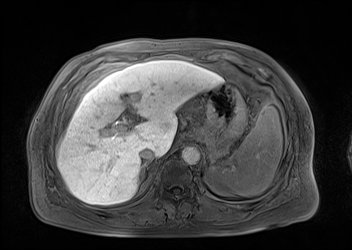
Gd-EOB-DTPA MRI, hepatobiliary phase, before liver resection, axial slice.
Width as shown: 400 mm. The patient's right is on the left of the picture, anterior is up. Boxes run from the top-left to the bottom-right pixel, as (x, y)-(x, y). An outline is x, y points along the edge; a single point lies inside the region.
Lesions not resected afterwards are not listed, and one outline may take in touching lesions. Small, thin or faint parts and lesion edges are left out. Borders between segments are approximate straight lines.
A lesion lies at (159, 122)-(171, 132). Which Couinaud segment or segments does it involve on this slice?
S1.
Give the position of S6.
Outline (61, 142) (138, 155) (140, 160) (139, 174) (137, 189) (133, 196) (112, 205) (90, 204) (78, 198) (69, 189) (57, 164) (58, 150).
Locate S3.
Outline (158, 60) (179, 60) (191, 63) (221, 75) (224, 81) (215, 87) (203, 90) (193, 95) (190, 99) (182, 103) (173, 113) (160, 113) (148, 119) (137, 114) (127, 101) (121, 71) (138, 63).
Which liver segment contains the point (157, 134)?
S1.
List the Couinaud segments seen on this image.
S1, S3, S4, S5 and S6.